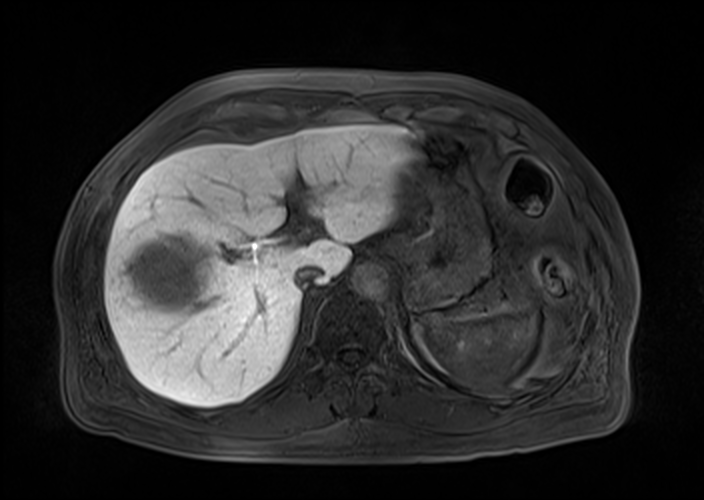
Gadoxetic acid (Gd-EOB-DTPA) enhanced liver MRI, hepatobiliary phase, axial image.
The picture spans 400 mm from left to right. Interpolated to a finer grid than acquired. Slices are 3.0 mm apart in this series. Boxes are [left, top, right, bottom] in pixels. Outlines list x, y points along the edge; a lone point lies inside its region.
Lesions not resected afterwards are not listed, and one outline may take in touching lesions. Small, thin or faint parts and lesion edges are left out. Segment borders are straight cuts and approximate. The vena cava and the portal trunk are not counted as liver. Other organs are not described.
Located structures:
- Liver: outline 338,126 407,128 407,159 395,176 387,221 347,244 351,257 337,275 316,285 319,267 295,270 291,279 301,297 279,369 243,399 219,405 184,403 144,385 120,347 106,305 112,230 138,178 182,150 253,146
- Spleen: outline 502,316 527,322 527,347 497,385 480,383 444,367 426,343 426,330 434,326 453,328
- Lesion: outline 166,232 191,232 213,244 213,263 205,293 195,303 177,311 156,309 140,301 132,293 126,269 126,260 132,250; lying in segment V; longest diameter 54 mm here; hypointense relative to the liver